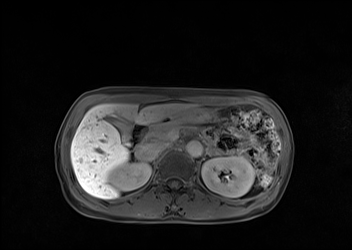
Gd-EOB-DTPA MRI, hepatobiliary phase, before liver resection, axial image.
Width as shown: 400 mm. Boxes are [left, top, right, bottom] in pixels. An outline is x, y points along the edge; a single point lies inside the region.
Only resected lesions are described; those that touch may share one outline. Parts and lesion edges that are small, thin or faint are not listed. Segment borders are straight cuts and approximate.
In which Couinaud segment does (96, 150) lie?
Segment V.
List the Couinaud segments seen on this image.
Segments III, IV, V and VI.